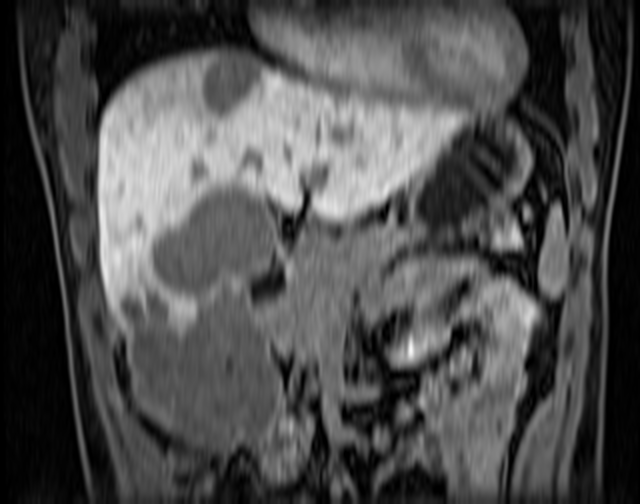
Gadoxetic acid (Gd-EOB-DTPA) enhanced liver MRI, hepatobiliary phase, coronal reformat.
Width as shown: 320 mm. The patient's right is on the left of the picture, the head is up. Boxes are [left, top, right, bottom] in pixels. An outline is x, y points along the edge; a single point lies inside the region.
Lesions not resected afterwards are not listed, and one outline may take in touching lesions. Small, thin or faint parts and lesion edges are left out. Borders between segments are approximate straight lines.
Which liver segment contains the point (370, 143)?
S2.
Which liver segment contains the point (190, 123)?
S8.
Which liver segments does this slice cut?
S2, S3, S4, S5 and S8.
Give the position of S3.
Outline 327,182 398,182 399,187 385,195 382,202 373,202 370,209 361,209 358,216 321,216 314,208 314,197 316,190 324,189.
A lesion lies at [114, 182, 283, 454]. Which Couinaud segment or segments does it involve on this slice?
S5.
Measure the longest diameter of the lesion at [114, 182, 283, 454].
About 138 mm.
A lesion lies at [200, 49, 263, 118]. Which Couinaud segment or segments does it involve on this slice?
S8.
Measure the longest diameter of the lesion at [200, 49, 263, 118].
About 39 mm.
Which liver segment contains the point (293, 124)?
S4.